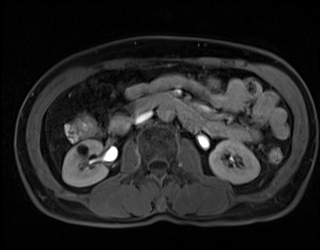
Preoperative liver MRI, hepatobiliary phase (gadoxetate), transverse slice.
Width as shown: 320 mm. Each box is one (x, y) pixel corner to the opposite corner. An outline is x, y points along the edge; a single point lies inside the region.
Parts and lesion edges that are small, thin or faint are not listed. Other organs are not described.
Anatomy and findings:
- Right paraspinal muscle group: outline 141,183 155,183 159,190 159,197 151,203 152,211 148,216 131,215 126,218 117,218 99,214 93,210 91,200 98,192 117,187 138,186
- Left paraspinal muscle group: outline 175,181 194,183 201,187 217,191 227,198 227,204 222,210 213,214 186,213 181,215 174,210 173,205 167,200 165,194 167,184